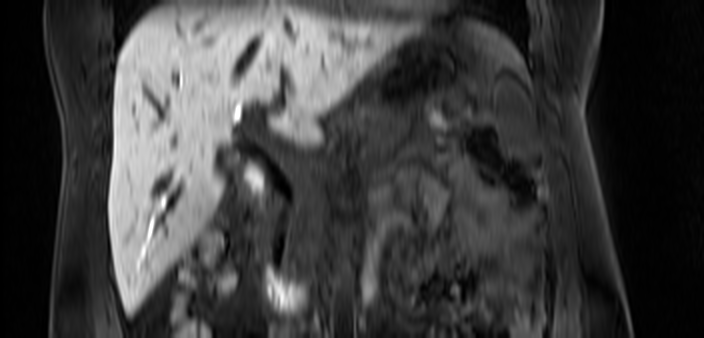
Liver MRI in the hepatobiliary phase after gadoxetic acid, coronal reconstruction from the axial series.
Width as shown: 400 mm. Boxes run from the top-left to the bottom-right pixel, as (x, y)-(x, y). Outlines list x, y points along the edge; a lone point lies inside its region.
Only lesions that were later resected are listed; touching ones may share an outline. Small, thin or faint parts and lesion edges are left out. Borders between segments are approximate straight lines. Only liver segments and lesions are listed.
{"Couinaud segment I": "outline (289, 105) (297, 111) (314, 111) (319, 117) (321, 141) (316, 147) (299, 147) (282, 131) (273, 131) (268, 125) (269, 116) (280, 116)", "Couinaud segment II": "outline (300, 11) (315, 11) (317, 16) (326, 16) (329, 21) (418, 21) (419, 30) (416, 36) (407, 36) (396, 47) (390, 47) (378, 62) (373, 62) (351, 85) (350, 94) (290, 94) (286, 78) (290, 33) (296, 30)", "Couinaud segment III": "outline (289, 95) (345, 95) (345, 98) (319, 116) (314, 110) (297, 110) (290, 104)", "Couinaud segment IV": "outline (264, 0) (267, 5) (288, 5) (291, 11) (299, 11) (299, 14) (295, 30) (289, 33) (285, 78) (272, 99) (248, 99) (252, 88) (252, 64) (264, 40)", "Couinaud segment V": "outline (114, 127) (233, 127) (237, 133) (231, 138) (237, 146) (221, 147) (211, 159) (215, 169) (223, 170) (223, 194) (217, 209) (179, 257) (165, 265) (130, 316) (118, 294) (108, 225)", "Couinaud segment VIII": "outline (162, 0) (263, 0) (263, 40) (251, 64) (251, 88) (236, 126) (114, 126) (114, 85) (120, 48) (138, 22) (148, 11) (154, 11)"}